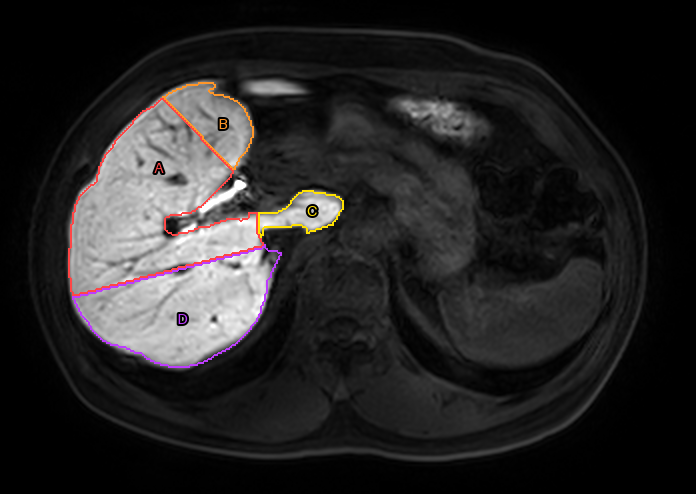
Gd-EOB-DTPA MRI, hepatobiliary phase, before liver resection, axial image, with lettered outlines.
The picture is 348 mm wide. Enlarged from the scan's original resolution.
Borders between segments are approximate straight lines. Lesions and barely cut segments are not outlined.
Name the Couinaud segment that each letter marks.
A: segment 8
B: segment 4
C: segment 1
D: segment 7